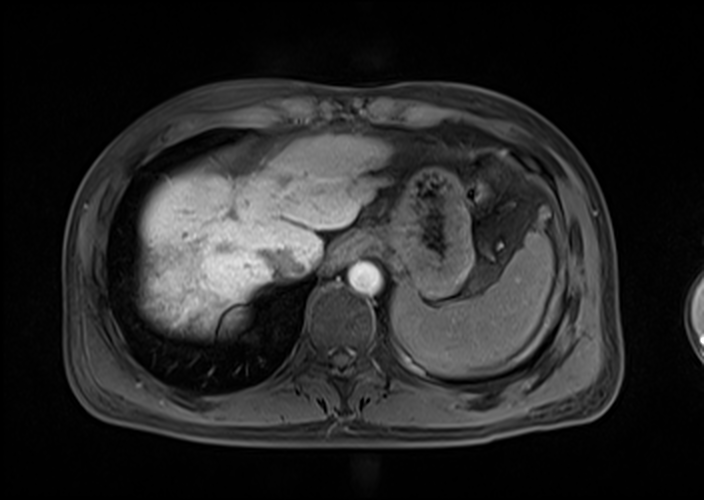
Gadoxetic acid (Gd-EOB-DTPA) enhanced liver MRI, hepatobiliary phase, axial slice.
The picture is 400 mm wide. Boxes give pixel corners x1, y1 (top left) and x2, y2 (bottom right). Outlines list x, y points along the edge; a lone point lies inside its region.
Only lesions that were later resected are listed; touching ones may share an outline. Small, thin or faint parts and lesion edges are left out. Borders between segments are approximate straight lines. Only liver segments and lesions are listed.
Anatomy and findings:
- Segment I: x1=284 y1=228 x2=323 y2=269
- Segment II: x1=280 y1=134 x2=391 y2=229
- Segment IV: outline 278,154 283,166 291,221 301,226 292,229 283,243 190,177 219,176 232,184 243,184 259,174
- Segment VII: x1=144 y1=266 x2=271 y2=335
- Segment VIII: outline 182,176 189,176 283,244 283,249 263,254 269,267 258,265 249,269 150,277 150,252 144,251 144,214 154,194 164,184